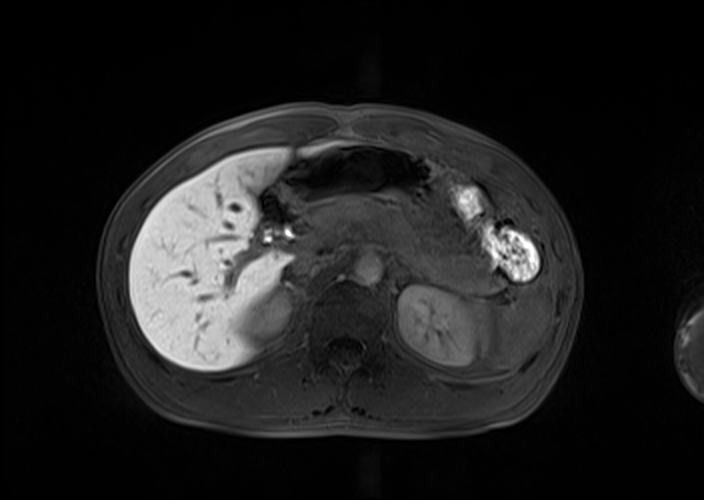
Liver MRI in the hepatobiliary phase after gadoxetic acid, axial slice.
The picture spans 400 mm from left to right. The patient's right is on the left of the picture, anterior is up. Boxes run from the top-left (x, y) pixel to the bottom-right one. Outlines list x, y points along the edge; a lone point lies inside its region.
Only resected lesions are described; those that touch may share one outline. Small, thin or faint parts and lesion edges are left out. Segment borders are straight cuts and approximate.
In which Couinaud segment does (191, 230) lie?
S8.
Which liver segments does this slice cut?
S3, S4, S7 and S8.